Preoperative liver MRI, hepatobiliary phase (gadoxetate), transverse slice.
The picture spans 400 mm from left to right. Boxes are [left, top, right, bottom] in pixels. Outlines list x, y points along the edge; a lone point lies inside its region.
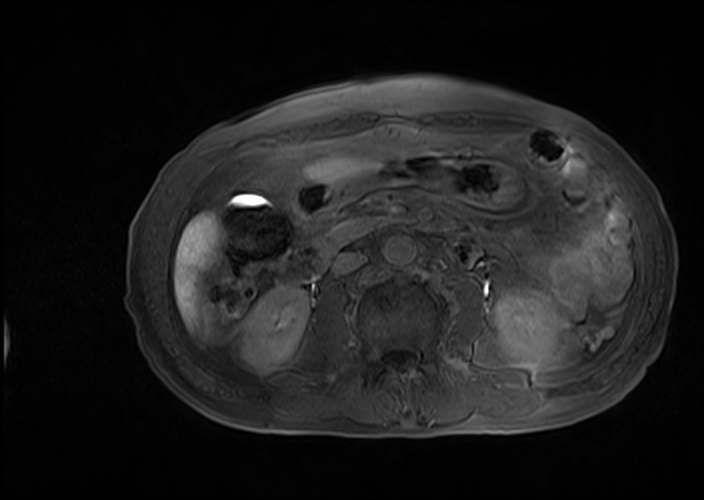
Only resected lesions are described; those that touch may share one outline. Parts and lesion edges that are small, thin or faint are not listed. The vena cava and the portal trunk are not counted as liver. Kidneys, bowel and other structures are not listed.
Findings:
- Liver: outline 204,210 219,216 219,235 215,249 195,268 193,315 186,319 176,299 176,256 190,218 and box [306, 156, 385, 179]
- Right back muscle group (paraspinal): (347, 402)
- Left back muscle group (paraspinal): (455, 398)
No resected lesion lies on this slice.